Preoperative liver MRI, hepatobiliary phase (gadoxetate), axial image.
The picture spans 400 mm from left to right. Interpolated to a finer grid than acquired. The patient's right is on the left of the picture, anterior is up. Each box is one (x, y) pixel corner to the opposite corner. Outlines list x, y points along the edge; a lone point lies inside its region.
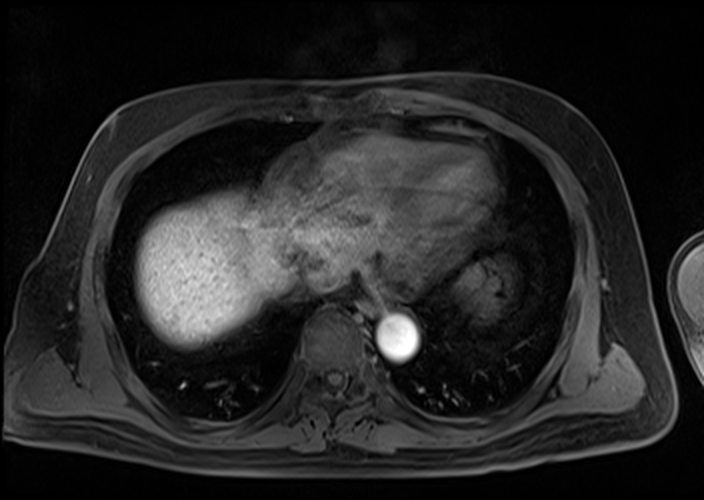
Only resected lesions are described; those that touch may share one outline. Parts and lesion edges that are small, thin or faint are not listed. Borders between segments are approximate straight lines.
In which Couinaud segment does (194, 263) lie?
Segment VIII (right anterior section, superior).
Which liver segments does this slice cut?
Segments IV, VII and VIII.